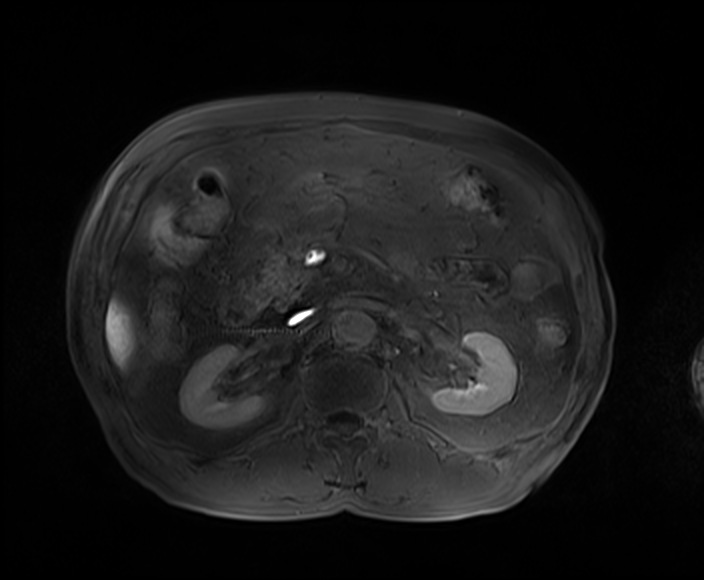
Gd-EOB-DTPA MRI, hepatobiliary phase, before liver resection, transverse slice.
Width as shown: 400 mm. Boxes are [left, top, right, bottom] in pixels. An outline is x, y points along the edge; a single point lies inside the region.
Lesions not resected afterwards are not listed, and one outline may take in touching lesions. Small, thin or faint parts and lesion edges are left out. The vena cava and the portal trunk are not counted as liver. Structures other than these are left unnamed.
The liver is seen at outline 110,302 117,304 123,310 131,334 131,349 125,363 116,361 106,337 106,310. The right paraspinal muscle group lies at outline 294,442 301,442 307,450 310,470 320,454 333,456 339,466 339,475 327,482 329,491 319,499 288,497 248,503 210,495 198,485 202,474 253,466 276,448. The left paraspinal muscle group lies at outline 392,440 425,446 440,462 465,456 493,464 501,483 487,499 469,505 420,505 415,497 397,503 370,499 358,466 368,454 381,454.
This slice passes through no resected lesion.